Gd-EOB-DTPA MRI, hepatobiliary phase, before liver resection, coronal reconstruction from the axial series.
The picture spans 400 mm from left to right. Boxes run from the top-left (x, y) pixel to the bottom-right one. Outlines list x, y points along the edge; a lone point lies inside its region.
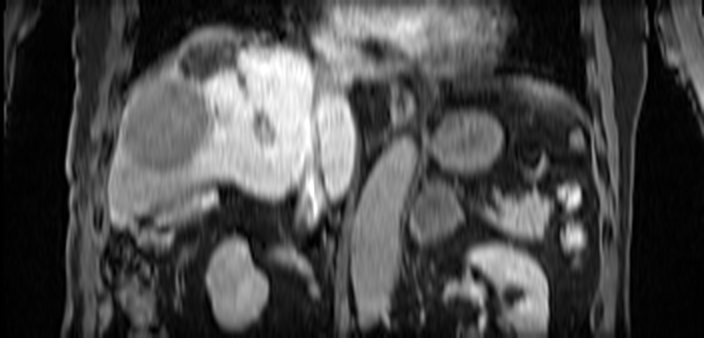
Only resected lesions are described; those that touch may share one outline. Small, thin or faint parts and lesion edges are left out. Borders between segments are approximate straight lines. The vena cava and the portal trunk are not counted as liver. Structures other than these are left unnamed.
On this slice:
- Liver: outline 183,42 260,42 263,48 291,48 312,63 311,114 327,100 346,100 349,107 355,167 343,194 334,200 326,194 314,142 287,194 248,194 233,179 220,179 218,184 171,189 166,200 157,200 142,216 113,226 108,175 118,122 140,80 150,79
- Focal liver lesion: outline 144,85 203,85 207,109 211,112 207,120 213,130 205,133 199,157 193,157 188,168 173,173 170,179 147,179 144,173 133,173 118,151 118,143 122,141 120,117 128,101; located in segments V and VIII; 64 mm across on this slice; hypointense relative to the liver